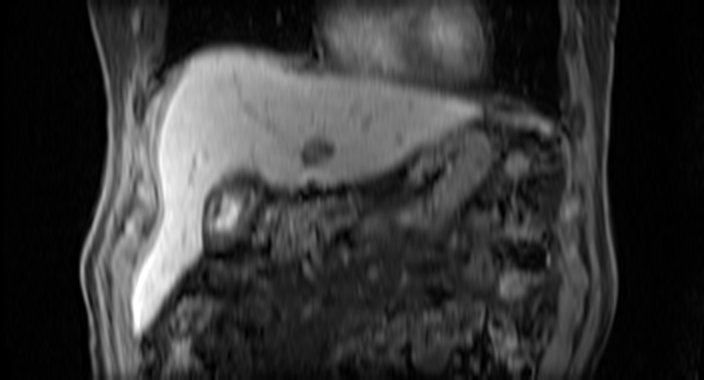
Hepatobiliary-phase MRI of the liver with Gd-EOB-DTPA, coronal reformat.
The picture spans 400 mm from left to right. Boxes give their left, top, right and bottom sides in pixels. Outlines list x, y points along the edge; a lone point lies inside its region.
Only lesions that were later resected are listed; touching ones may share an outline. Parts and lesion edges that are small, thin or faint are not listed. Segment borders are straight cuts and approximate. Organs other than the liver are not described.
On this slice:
- Segment II: outline (385, 79) (388, 84) (412, 84) (415, 90) (460, 95) (463, 100) (473, 101) (477, 114) (471, 115) (469, 120) (461, 120) (458, 126) (453, 126) (442, 136) (435, 136) (433, 141) (343, 142) (343, 137) (384, 114)
- Segment III: left=310, top=142, right=419, bottom=178
- Segment IV: outline (222, 48) (264, 53) (291, 74) (382, 79) (383, 114) (341, 141) (311, 141) (303, 147) (303, 162) (311, 164) (304, 184) (271, 184) (254, 168) (238, 168) (232, 136) (168, 109) (186, 64)
- Segment V: outline (160, 153) (231, 153) (237, 159) (237, 168) (225, 178) (219, 178) (207, 191) (201, 212) (201, 246) (197, 257) (177, 275) (151, 320) (144, 326) (135, 326) (134, 286) (164, 220)
- Segment VIII: outline (167, 110) (173, 116) (184, 116) (186, 121) (200, 121) (211, 132) (232, 137) (231, 152) (159, 152) (158, 143)
This slice passes through no resected lesion.